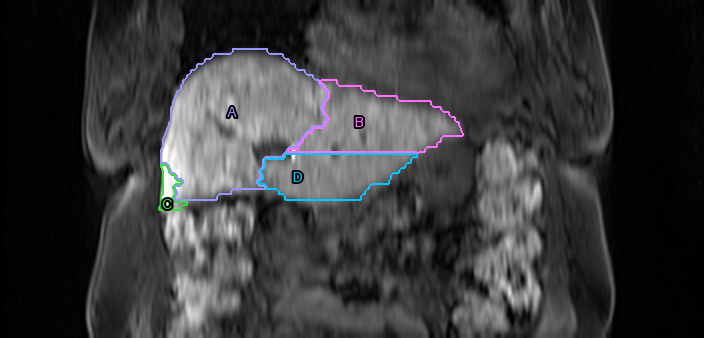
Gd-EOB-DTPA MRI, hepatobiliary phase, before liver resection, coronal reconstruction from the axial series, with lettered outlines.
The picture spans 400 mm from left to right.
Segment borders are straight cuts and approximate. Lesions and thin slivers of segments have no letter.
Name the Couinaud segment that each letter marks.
A: Couinaud segment IV
B: Couinaud segment II
C: Couinaud segment V
D: Couinaud segment III